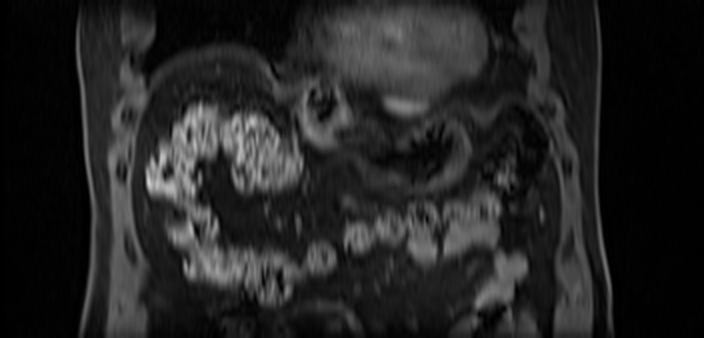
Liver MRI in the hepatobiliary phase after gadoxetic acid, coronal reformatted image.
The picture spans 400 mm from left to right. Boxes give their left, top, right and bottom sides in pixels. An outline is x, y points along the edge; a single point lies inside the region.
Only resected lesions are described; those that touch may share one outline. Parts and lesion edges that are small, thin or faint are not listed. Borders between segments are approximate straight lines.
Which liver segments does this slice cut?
Couinaud segment II.
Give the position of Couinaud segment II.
(406, 103).